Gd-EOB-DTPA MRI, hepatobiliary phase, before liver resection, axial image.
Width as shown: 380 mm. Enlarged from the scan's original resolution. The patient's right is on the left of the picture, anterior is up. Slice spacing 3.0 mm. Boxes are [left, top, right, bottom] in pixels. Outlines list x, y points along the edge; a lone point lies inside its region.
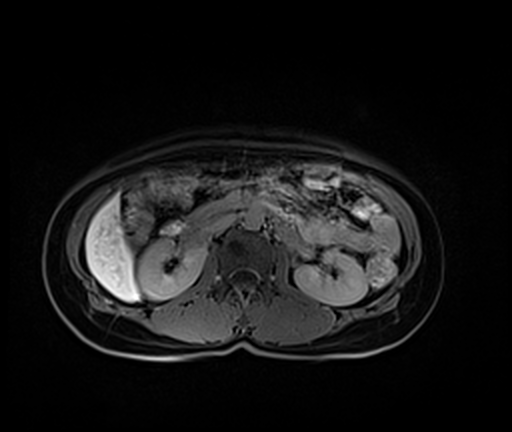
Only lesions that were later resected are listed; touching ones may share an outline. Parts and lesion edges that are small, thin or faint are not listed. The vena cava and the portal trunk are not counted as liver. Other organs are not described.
The liver is seen at [86, 198, 137, 301]. The right paraspinal muscle group (erector spinae) occupies [152, 298, 239, 341]. The left paraspinal muscle group (erector spinae) is seen at [248, 298, 337, 343].
This slice passes through no resected lesion.